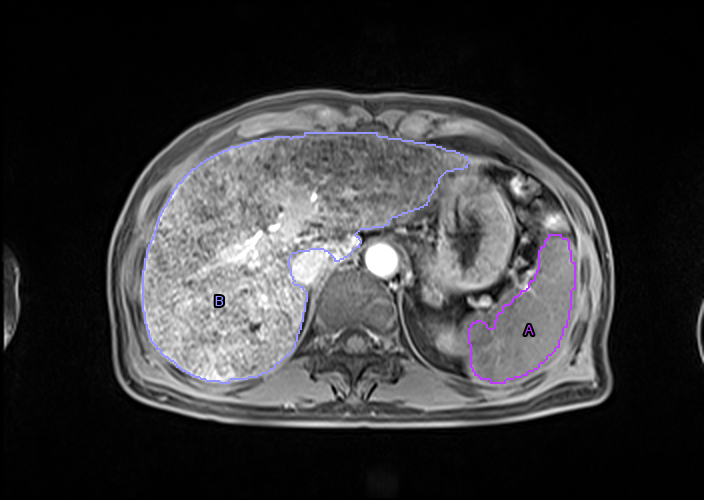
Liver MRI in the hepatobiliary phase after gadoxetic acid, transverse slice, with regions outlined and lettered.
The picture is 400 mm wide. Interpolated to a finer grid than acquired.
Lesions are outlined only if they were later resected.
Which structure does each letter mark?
A: spleen
B: liver